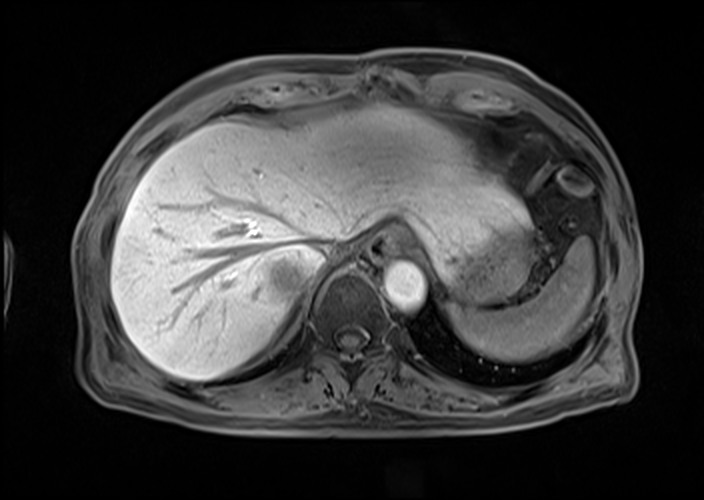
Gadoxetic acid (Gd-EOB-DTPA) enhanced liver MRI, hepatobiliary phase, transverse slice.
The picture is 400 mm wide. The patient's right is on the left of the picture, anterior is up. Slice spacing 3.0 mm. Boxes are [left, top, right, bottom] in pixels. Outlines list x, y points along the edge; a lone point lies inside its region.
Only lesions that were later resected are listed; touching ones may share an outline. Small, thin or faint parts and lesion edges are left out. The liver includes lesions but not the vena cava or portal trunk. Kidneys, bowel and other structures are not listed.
Liver: outline 386,102 409,108 457,134 469,148 471,163 529,208 535,229 516,233 461,261 436,259 399,213 376,221 349,239 314,241 323,263 287,302 277,331 245,363 211,379 180,379 160,371 124,333 108,275 126,198 148,166 168,146 218,120 289,134. The spleen lies at outline 582,238 589,242 593,252 593,285 567,333 556,337 545,349 521,355 476,349 473,343 466,341 456,325 456,312 499,312 531,302 544,291 548,280 562,269 570,248 579,244. The hepatic lesion occupies outline 284,258 293,260 298,266 301,266 305,270 303,272 305,281 301,284 299,293 278,291 272,285 272,278 270,277 272,275 272,270 274,269 274,266, 22 mm across on this slice, hypointense to the surrounding liver.